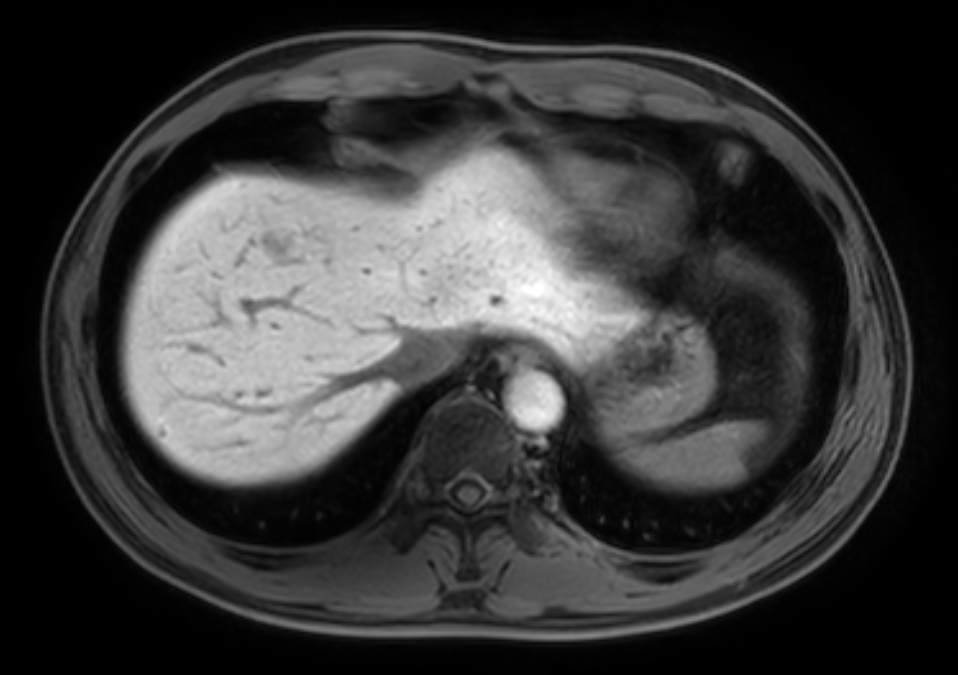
Gd-EOB-DTPA MRI, hepatobiliary phase, before liver resection, transverse slice.
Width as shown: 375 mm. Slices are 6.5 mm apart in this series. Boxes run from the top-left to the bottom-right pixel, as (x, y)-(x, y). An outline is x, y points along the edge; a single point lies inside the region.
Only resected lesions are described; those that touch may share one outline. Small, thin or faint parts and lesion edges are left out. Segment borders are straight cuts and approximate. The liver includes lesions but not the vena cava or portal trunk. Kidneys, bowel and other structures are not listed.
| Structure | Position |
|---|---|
| liver | outline (477, 149) (507, 152) (532, 170) (563, 211) (561, 240) (573, 265) (612, 285) (639, 312) (629, 331) (599, 357) (576, 363) (526, 331) (479, 325) (405, 329) (396, 346) (360, 375) (391, 386) (386, 402) (327, 460) (285, 479) (211, 479) (160, 447) (131, 401) (125, 329) (143, 260) (182, 205) (214, 181) (238, 174) (352, 184) (400, 197) |
| spleen | outline (718, 423) (752, 423) (756, 427) (752, 442) (741, 454) (741, 473) (737, 477) (722, 480) (721, 484) (668, 484) (667, 480) (656, 480) (652, 473) (645, 473) (641, 454) (649, 447) (698, 435) |
This slice passes through no resected lesion.